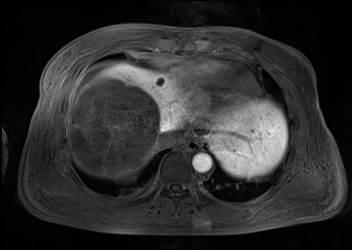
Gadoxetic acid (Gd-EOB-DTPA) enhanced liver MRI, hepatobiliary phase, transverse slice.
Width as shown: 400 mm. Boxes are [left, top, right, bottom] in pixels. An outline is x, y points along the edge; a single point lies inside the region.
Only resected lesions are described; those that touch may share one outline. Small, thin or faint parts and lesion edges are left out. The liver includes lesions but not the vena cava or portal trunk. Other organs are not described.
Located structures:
- Liver: outline 117,63 126,63 164,74 171,81 177,95 182,100 187,114 172,129 158,134 159,145 156,153 134,175 126,178 104,179 81,170 75,164 68,146 68,121 76,93 99,71 and outline 250,102 268,103 275,105 280,109 288,128 286,148 279,162 269,172 236,177 224,168 221,161 211,149 208,135 210,132 210,126 216,116 236,106
- Lesion: outline 99,76 104,78 118,78 127,84 137,84 141,86 159,107 159,133 152,152 141,164 119,174 102,174 87,168 74,157 71,149 70,115 76,93 81,91 90,80; measuring 115 mm on this slice; hypointense to the surrounding liver